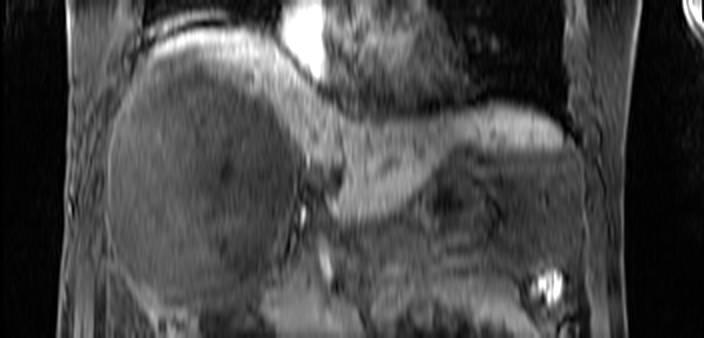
Preoperative liver MRI, hepatobiliary phase (gadoxetate), coronal reconstruction from the axial series.
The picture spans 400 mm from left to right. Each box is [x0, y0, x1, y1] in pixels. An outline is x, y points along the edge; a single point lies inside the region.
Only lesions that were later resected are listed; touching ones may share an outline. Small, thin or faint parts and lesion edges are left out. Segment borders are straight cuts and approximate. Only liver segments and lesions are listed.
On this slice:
- Segment II: (366, 153)
- Segment III: (360, 198)
- Segment IV: (326, 125)
- Segment V: (176, 242)
- Segment VIII: (214, 102)
- Hepatic lesion: [108, 48, 305, 321]; in segments V and VIII; 158 mm across on this slice; hypointense relative to the liver